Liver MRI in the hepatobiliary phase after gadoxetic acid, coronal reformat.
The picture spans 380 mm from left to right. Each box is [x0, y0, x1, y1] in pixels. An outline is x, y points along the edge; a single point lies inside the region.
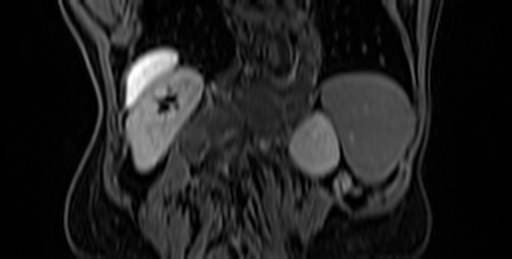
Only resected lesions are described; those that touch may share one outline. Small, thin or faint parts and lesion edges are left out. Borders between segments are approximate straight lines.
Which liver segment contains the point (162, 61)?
S7.
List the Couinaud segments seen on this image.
S7.